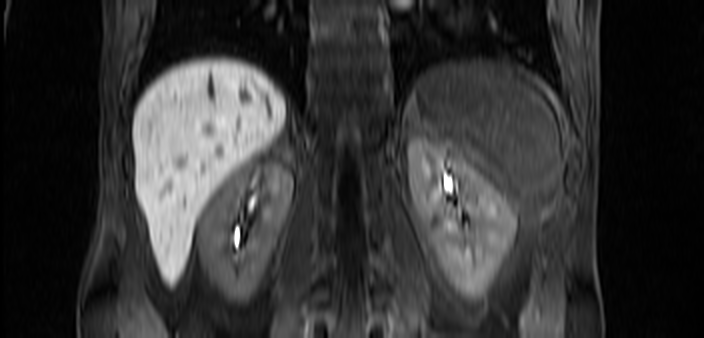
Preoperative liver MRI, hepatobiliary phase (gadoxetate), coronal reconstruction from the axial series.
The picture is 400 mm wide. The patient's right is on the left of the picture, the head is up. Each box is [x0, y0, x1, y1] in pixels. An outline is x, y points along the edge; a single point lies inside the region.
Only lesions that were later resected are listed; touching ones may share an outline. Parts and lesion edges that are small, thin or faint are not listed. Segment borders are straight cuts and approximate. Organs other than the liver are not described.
Segment 6: outline 134,137 271,138 270,142 262,142 244,163 231,168 227,178 209,191 209,199 195,217 191,246 174,284 164,283 148,230 148,217 134,194. Segment 7: [132, 58, 285, 137].